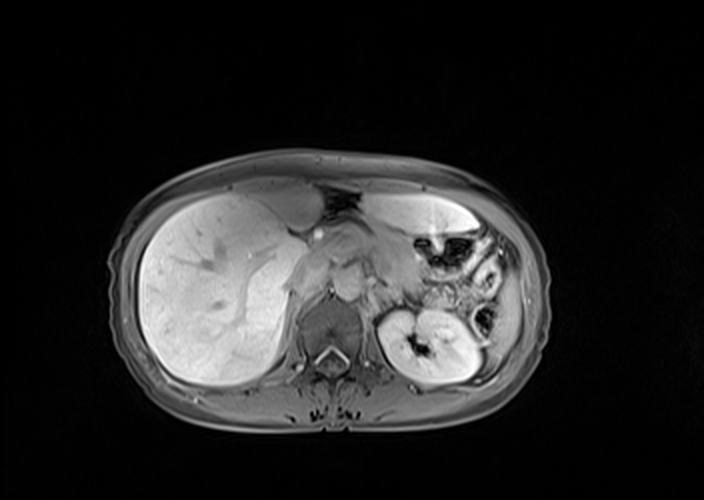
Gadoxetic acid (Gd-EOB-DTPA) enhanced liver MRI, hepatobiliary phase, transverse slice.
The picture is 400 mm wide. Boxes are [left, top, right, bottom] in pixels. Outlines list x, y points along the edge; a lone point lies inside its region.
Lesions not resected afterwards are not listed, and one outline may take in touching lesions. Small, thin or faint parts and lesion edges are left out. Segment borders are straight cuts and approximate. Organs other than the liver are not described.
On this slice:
- Segment 3: [360, 192, 479, 233]
- Segment 5: outline 226,194 261,204 279,218 288,236 299,238 307,246 307,251 299,256 283,284 287,307 142,261 142,252 152,236 174,214 190,204
- Segment 6: outline 140,262 283,306 283,335 269,367 257,379 239,385 196,385 170,375 148,349 142,333 138,317
No lesion that was later resected is cut by this slice.